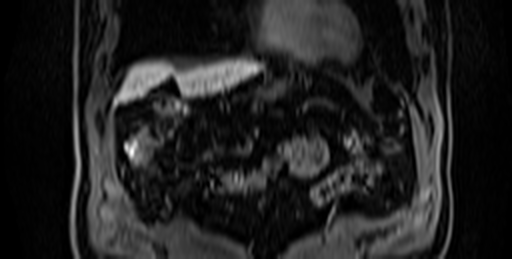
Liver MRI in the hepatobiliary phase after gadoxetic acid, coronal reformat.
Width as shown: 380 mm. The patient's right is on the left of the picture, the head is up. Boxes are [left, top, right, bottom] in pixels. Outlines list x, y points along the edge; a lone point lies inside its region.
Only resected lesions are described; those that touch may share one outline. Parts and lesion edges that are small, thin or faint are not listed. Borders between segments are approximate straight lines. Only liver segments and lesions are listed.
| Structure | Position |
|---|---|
| segment II | outline 236,57 257,61 257,71 244,80 178,80 178,73 194,69 196,65 214,65 216,61 234,61 |
| segment III | outline 178,81 237,81 237,83 231,84 228,88 221,88 218,92 207,92 204,96 183,96 |
| segment IV | outline 140,61 167,61 175,69 177,76 167,76 142,96 135,96 132,100 117,100 128,69 132,65 138,65 |
No resected lesion lies on this slice.